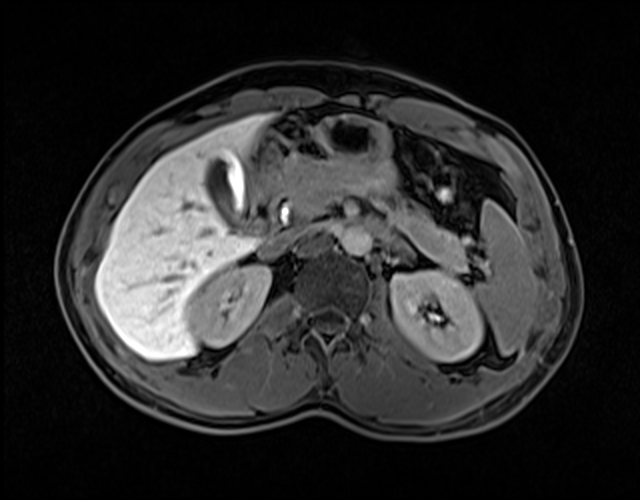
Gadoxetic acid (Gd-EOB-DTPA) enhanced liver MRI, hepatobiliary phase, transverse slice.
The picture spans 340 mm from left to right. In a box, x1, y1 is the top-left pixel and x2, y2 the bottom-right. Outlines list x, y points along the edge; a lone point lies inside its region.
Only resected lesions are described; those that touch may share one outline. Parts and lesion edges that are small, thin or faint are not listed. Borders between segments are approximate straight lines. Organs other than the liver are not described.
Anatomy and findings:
- Segment 4: (238, 136)
- Segment 5: (169, 211)
- Segment 6: (144, 295)